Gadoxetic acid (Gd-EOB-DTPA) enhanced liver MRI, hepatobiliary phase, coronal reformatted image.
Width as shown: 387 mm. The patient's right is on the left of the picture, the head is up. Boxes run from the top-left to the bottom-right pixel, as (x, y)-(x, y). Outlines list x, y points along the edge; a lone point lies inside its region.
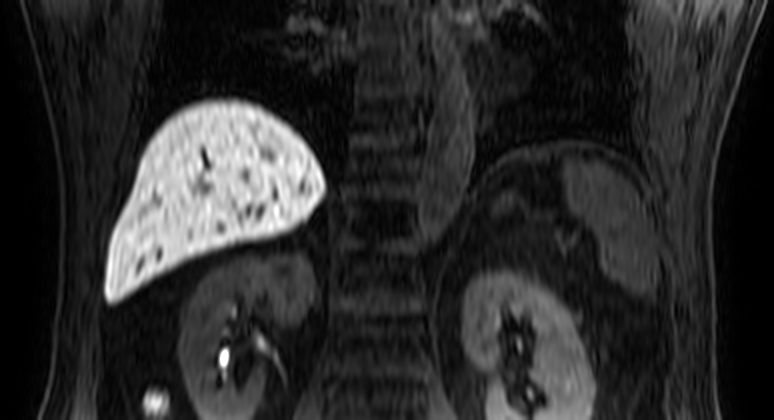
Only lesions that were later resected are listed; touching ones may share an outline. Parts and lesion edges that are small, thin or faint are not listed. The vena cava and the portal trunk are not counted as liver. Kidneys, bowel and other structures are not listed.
The liver lies at (104, 100)-(323, 299). Spleen: (570, 160)-(661, 299).
No resected lesion lies on this slice.